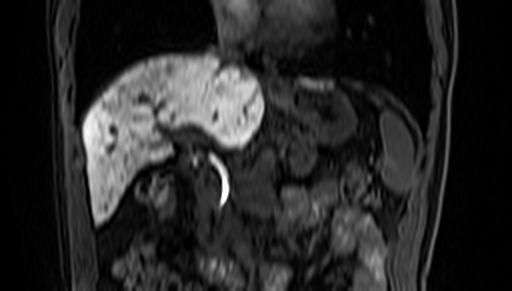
Hepatobiliary-phase MRI of the liver with Gd-EOB-DTPA, coronal reformatted image.
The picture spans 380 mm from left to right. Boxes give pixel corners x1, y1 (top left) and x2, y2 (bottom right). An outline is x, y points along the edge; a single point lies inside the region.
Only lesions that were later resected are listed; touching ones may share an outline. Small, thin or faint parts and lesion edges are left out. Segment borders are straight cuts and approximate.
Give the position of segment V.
Outline 84,129 158,129 163,140 171,146 169,156 164,157 162,161 148,161 146,165 135,170 131,180 119,195 115,208 103,221 94,221 92,213.
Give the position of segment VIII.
Outline 164,53 207,53 217,61 217,116 210,129 202,124 179,124 177,128 172,124 157,124 155,128 84,128 92,106 122,73 140,61 162,57.
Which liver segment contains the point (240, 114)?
Segment I.
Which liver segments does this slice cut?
Segments I, IV, V and VIII.